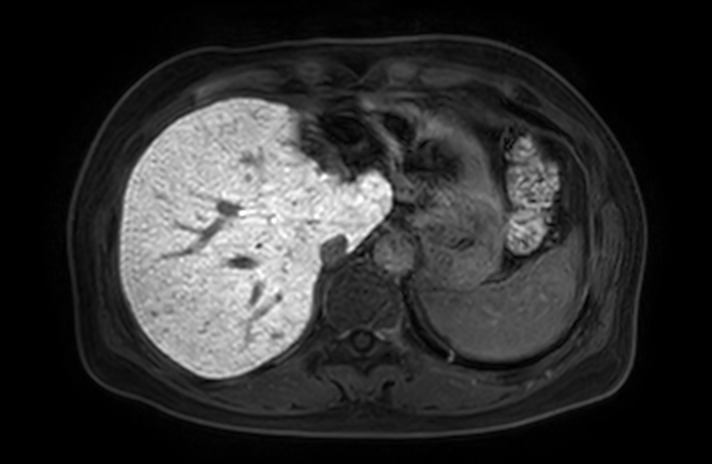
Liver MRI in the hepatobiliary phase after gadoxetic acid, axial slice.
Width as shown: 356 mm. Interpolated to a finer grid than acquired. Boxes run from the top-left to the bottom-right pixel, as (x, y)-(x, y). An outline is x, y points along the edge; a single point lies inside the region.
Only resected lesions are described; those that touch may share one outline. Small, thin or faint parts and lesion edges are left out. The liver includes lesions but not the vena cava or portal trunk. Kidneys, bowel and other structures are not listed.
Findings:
- Liver: (120, 98)-(391, 377)
- Spleen: outline (572, 232) (583, 240) (575, 299) (561, 331) (543, 345) (507, 357) (488, 357) (464, 351) (430, 319) (422, 301) (424, 288) (457, 296) (507, 282) (544, 254) (555, 252)
No resected lesion lies on this slice.